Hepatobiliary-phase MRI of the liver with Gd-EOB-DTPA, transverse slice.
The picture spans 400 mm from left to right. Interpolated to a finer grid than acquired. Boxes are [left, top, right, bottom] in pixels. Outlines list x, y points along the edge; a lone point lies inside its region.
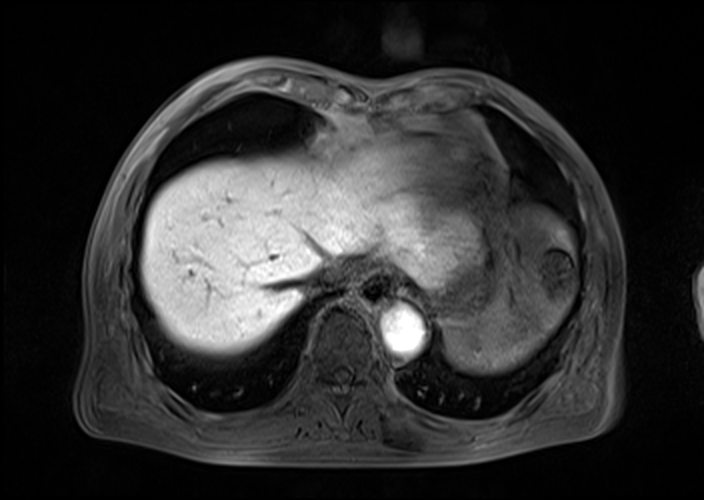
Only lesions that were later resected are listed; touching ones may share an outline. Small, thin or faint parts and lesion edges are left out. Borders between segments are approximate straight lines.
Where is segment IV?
Outline 248,156 309,158 333,174 333,255 322,253 317,267 310,267 271,229 244,213 237,203 214,189 207,179 202,179 192,169 216,158.
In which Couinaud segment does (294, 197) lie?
Segment IV.
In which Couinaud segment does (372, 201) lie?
Segment II.
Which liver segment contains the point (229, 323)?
Segment VII.
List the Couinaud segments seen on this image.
Segments II, IV, VII and VIII.
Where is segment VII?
[146, 292, 299, 355].